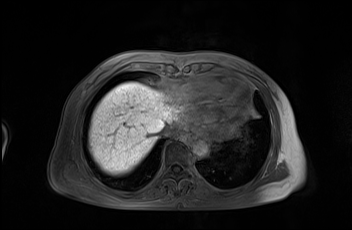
Preoperative liver MRI, hepatobiliary phase (gadoxetate), axial image.
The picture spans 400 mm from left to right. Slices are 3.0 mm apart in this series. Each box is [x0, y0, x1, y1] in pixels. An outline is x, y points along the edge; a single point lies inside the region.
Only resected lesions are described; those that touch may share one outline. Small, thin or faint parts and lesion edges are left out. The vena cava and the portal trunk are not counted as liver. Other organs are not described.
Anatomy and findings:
- Liver: [90, 81, 180, 172]
No resected lesion lies on this slice.